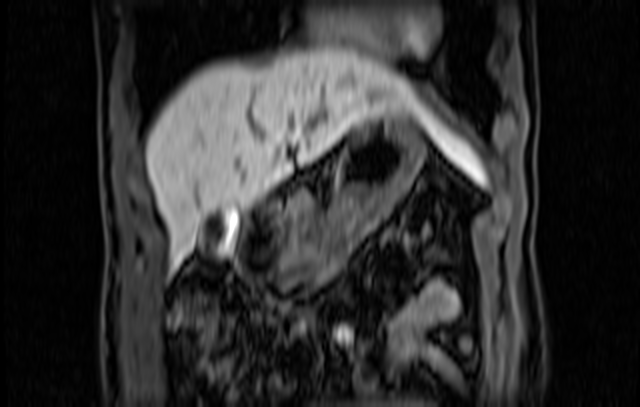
Hepatobiliary-phase MRI of the liver with Gd-EOB-DTPA, coronal reconstruction from the axial series.
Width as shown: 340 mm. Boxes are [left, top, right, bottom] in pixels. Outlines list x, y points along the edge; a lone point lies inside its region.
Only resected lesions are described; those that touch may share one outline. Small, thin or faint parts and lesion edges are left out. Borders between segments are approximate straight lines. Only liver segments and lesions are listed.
Couinaud segment II lies at outline 317,45 350,45 353,51 377,57 407,80 417,100 427,108 429,117 415,118 412,112 381,112 378,118 303,118 302,103 310,83 310,51. Couinaud segment III lies at outline 301,118 361,119 361,122 353,123 350,129 345,129 339,139 332,146 327,146 312,163 299,163 296,131 and outline 429,118 435,124 440,124 449,136 454,136 457,141 462,141 463,145 469,148 479,173 485,176 486,186 479,186 470,174 460,168 456,159 444,151 440,142 424,122 424,119. Couinaud segment IV is seen at outline 291,51 309,51 309,83 297,120 295,146 287,148 289,173 244,208 238,202 218,208 214,163 220,111 218,63 244,62 247,68 266,68 274,57 288,57. Couinaud segment V is seen at outline 148,164 215,165 217,208 211,208 203,216 193,247 176,265 172,264 170,233 158,207. Couinaud segment VIII occupies outline 201,68 217,68 215,94 219,111 215,114 213,163 148,163 148,137 156,120 176,91.
No lesion that was later resected is cut by this slice.